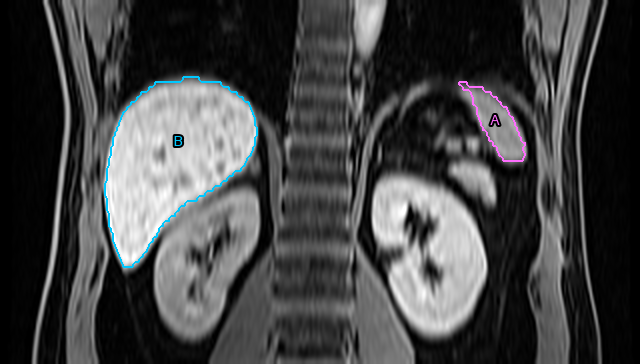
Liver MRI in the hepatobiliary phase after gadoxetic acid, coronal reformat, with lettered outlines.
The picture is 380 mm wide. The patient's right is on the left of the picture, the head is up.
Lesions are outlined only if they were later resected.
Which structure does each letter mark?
A: spleen
B: liver